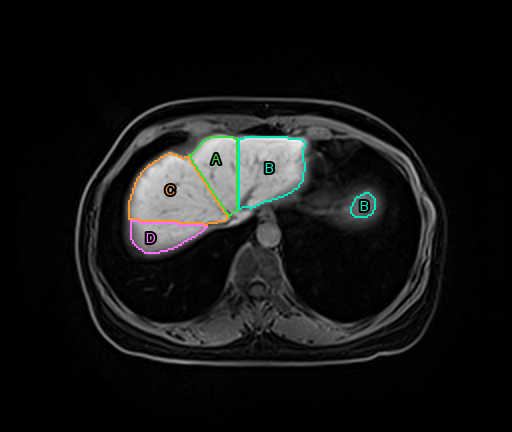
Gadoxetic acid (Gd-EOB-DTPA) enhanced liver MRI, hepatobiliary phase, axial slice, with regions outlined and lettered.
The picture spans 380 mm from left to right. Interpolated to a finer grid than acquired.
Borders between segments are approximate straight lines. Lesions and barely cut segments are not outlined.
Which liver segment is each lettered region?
A: S4
B: S2
C: S8
D: S7